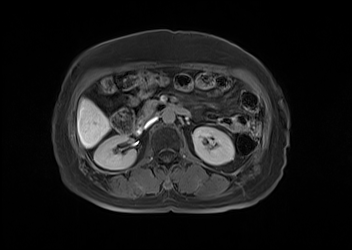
Liver MRI in the hepatobiliary phase after gadoxetic acid, axial image.
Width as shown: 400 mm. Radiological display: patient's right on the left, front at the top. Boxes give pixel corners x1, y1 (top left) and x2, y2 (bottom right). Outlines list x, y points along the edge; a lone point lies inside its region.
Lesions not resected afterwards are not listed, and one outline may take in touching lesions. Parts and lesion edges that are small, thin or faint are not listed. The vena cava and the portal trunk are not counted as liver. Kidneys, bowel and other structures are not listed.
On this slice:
- Liver: x1=77 y1=98 x2=110 y2=148
- Right back muscle group (paraspinal): x1=110 y1=169 x2=165 y2=195
- Left back muscle group (paraspinal): x1=172 y1=166 x2=228 y2=196
No resected lesion lies on this slice.